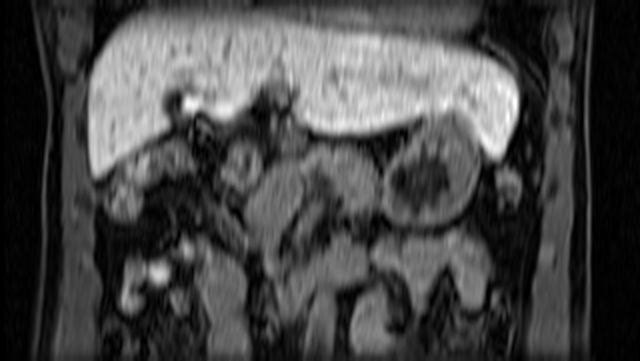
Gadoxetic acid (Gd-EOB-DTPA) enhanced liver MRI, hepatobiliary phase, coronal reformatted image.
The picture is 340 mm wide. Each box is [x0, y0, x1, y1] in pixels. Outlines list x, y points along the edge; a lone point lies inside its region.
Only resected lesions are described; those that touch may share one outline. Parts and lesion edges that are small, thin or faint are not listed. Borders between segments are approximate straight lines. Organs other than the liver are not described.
{"Couinaud segment II": "outline 301,28 382,28 385,34 406,34 408,39 436,39 439,45 454,45 457,51 486,56 489,62 509,74 515,94 292,95 288,80 300,54", "Couinaud segment III": "outline 515,95 515,122 503,150 495,156 458,106 448,112 417,112 400,123 385,123 382,129 329,134 305,123 292,105 292,96", "Couinaud segment IV": "outline 208,6 240,6 243,11 262,11 265,17 286,17 289,23 309,24 299,29 299,54 287,83 261,84 233,117 212,117 210,97 204,94 210,83 204,15", "Couinaud segment V": "outline 163,112 167,128 154,140 145,140 124,157 117,157 102,174 92,173 88,113", "Couinaud segment VIII": "outline 149,6 207,6 203,12 207,88 171,89 161,102 162,112 88,112 90,80 104,46 121,23"}